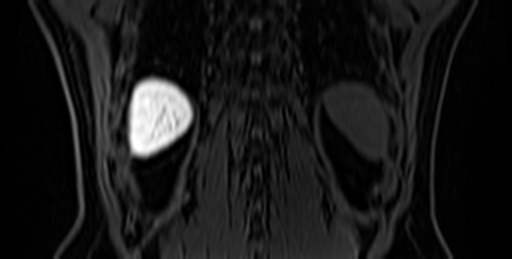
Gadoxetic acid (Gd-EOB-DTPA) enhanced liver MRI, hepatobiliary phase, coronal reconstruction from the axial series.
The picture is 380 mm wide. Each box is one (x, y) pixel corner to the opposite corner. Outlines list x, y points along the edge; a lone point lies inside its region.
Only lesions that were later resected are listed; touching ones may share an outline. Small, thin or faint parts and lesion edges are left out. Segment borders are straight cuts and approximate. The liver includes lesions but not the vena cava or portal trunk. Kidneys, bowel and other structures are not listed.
Liver: (130, 81) to (189, 153). The spleen is seen at (328, 89) to (385, 153).